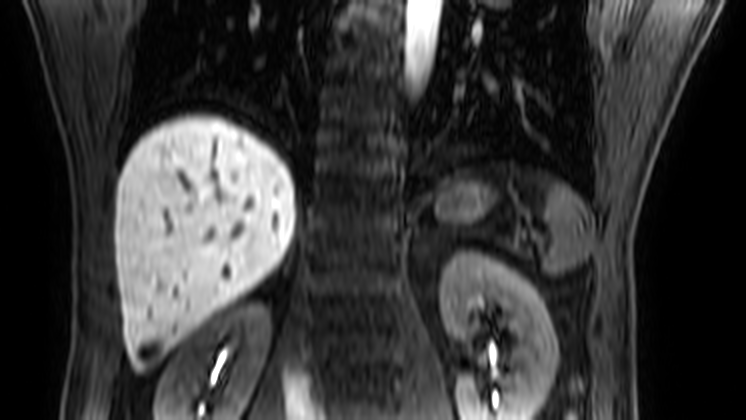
Liver MRI in the hepatobiliary phase after gadoxetic acid, coronal reconstruction from the axial series.
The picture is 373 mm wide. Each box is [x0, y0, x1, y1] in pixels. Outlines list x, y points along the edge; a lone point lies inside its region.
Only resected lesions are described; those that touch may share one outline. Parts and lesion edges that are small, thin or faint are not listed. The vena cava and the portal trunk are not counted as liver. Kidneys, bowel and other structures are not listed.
Findings:
- Liver: [116, 112, 295, 371]
- Spleen: [546, 184, 587, 270]
- Liver lesion: [138, 340, 163, 367]; longest diameter 15 mm here; hypointense relative to the liver